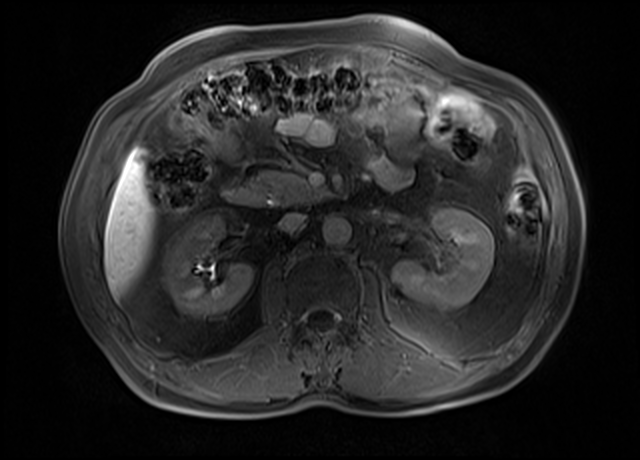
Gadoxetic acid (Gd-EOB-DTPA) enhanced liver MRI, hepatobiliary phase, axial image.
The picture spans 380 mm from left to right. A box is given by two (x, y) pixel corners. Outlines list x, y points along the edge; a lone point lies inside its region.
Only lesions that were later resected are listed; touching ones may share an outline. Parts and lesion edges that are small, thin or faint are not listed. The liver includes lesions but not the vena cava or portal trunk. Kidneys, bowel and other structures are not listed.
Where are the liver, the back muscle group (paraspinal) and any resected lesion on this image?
The liver occupies (106, 148)-(151, 295). The right back muscle group (paraspinal) lies at (188, 346)-(313, 399). The left back muscle group (paraspinal) occupies (328, 344)-(459, 397).